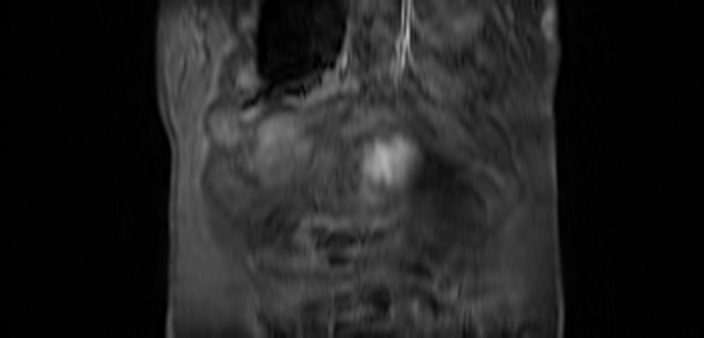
Preoperative liver MRI, hepatobiliary phase (gadoxetate), coronal reformatted image.
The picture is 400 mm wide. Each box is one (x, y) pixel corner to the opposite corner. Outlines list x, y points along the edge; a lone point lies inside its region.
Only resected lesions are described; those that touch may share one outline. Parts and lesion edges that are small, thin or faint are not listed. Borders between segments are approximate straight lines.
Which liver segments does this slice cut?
Couinaud segments III and IV.
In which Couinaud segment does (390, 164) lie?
Couinaud segment III.